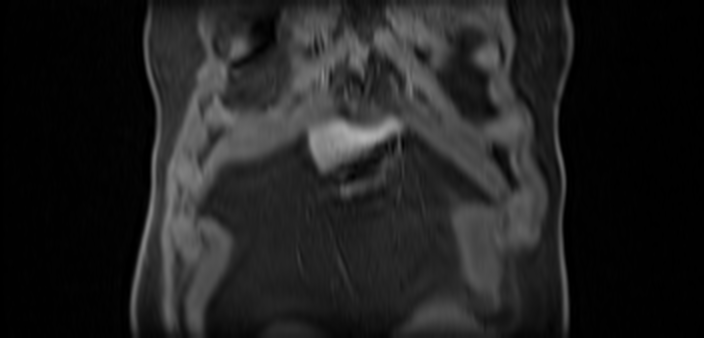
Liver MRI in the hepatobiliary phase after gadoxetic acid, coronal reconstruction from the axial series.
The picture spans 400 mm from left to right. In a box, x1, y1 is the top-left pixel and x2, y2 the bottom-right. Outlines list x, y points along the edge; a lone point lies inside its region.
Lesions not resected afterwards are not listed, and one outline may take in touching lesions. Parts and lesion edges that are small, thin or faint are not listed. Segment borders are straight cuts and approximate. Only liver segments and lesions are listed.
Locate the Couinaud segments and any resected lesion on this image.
Segment 3 is seen at outline 385,116 392,116 399,122 398,131 391,131 378,147 367,147 357,157 335,163 328,173 320,172 316,154 308,141 315,127 326,127 329,121 344,121 347,127 382,127.
No resected lesion lies on this slice.